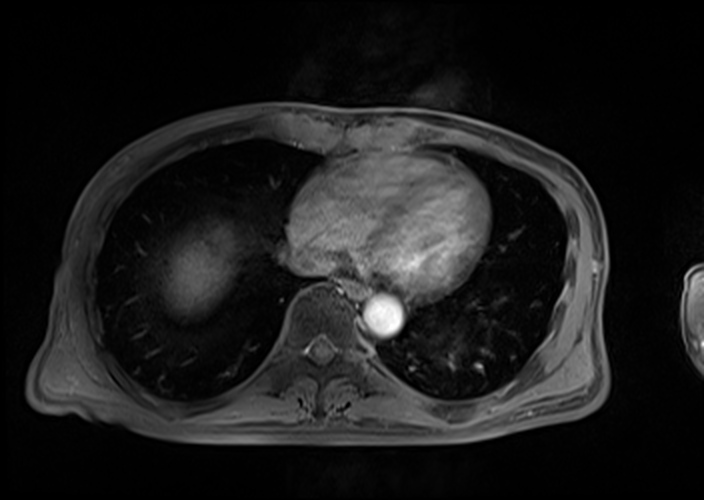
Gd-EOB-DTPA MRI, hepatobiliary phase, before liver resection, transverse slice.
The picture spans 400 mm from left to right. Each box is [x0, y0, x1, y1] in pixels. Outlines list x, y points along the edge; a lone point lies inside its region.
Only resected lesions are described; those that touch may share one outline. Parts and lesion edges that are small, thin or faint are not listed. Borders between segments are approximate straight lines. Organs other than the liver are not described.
Segment VIII: (193, 278).
No resected lesion lies on this slice.